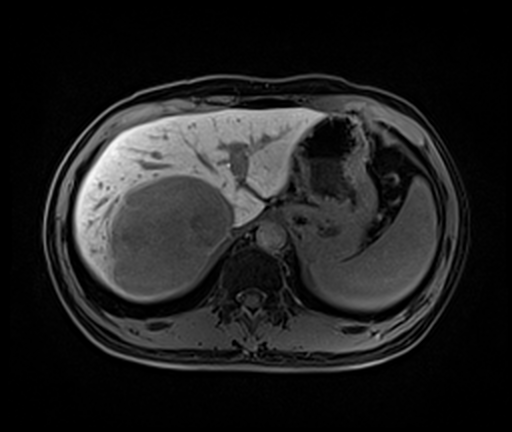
Preoperative liver MRI, hepatobiliary phase (gadoxetate), transverse slice.
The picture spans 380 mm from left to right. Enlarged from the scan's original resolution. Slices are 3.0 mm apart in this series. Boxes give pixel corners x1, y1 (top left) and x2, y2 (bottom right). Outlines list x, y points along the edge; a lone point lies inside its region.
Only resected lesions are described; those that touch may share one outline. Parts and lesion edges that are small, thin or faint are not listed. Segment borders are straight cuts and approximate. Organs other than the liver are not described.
Segment I lies at outline 228,184 237,184 251,190 263,202 263,209 247,223 236,225 234,221 234,210 222,193 222,188. Segment III lies at outline 272,108 307,108 319,112 321,117 295,142 289,154 287,175 283,185 275,193 260,197 248,187 246,181 248,146 242,143 240,137 238,110. Segment IV: outline 220,110 237,110 241,138 239,143 229,146 229,167 235,176 235,183 228,183 223,187 220,187 218,178 180,119 180,116 186,114 205,114. Segment VII occupies outline 78,200 112,204 227,208 233,210 233,223 229,233 219,242 213,250 213,255 193,281 163,297 132,299 112,289 96,275 84,259 76,239. Segment VIII is seen at outline 172,116 179,116 217,178 221,193 231,209 78,199 86,176 104,150 122,132. The lesion lies at outline 162,176 199,176 217,186 233,204 233,223 229,224 229,233 193,281 159,293 132,293 112,281 112,220 120,209 124,194, lying in segment VII, partly also segment VIII, longest diameter 107 mm here, hypointense relative to the liver.